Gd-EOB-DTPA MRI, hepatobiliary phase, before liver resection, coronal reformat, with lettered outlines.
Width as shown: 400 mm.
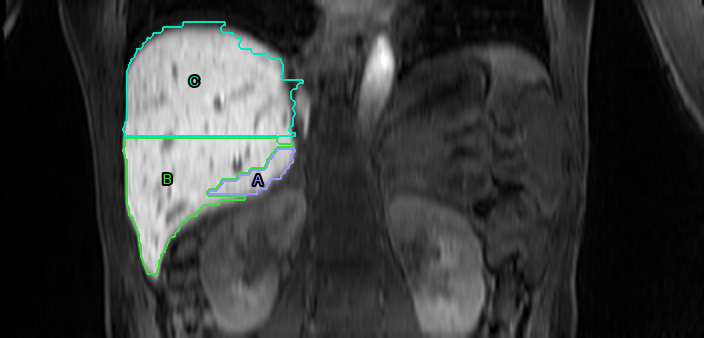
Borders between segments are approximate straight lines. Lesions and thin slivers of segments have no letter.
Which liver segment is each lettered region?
A: Couinaud segment VI
B: Couinaud segment V
C: Couinaud segment VIII